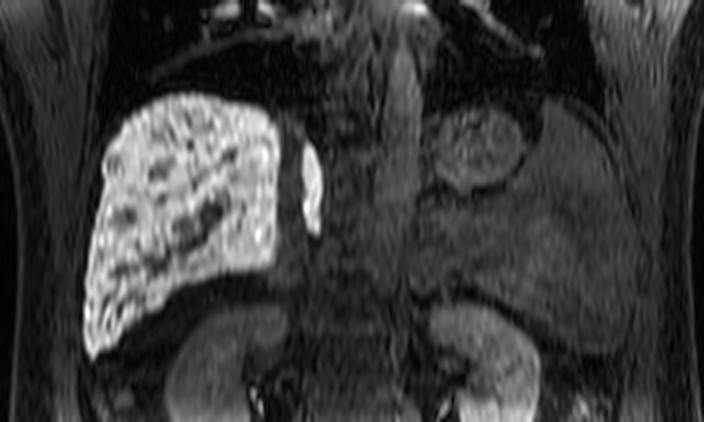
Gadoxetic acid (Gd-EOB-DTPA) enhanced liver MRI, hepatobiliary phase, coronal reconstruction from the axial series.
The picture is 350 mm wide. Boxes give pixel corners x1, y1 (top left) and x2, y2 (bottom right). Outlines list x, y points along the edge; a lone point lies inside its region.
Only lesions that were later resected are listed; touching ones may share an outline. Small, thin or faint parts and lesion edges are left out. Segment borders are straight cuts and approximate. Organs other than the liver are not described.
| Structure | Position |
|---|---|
| segment I | outline 304,145 313,145 321,165 323,191 319,211 323,214 323,219 317,226 318,232 305,232 306,222 300,215 304,207 302,203 304,199 302,187 |
| segment V | outline 105,185 245,185 277,213 279,225 291,222 273,234 285,246 271,250 281,254 271,262 277,268 217,268 171,284 163,308 136,317 117,334 120,341 89,357 80,314 |
| segment VI | outline 246,185 273,185 275,190 273,194 273,199 275,202 275,207 279,211 271,212 268,206 264,203 262,198 260,196 257,196 250,188 247,188 |
| segment VII | outline 254,109 259,109 275,129 279,163 273,184 246,184 244,157 240,153 250,139 246,129 254,119 |
| segment VIII | outline 185,92 208,96 222,104 248,104 253,109 253,119 245,129 249,139 239,153 243,157 245,184 106,184 102,171 104,157 120,135 122,125 142,109 150,109 157,100 183,96 |
No resected lesion lies on this slice.